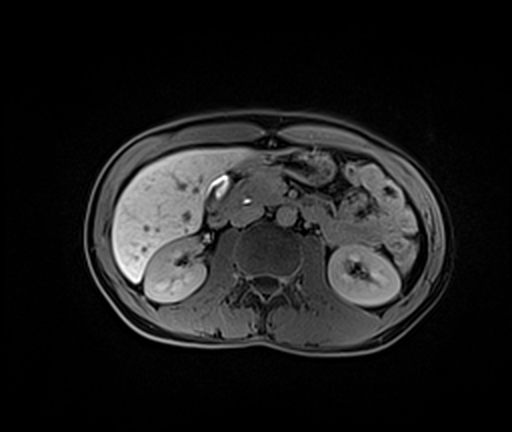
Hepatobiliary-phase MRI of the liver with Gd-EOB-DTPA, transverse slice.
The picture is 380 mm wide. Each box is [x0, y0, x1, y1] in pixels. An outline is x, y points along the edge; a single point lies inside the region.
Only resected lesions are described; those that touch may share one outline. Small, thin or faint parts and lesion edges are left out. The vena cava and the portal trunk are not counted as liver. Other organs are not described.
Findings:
- Liver: outline 236,148 247,150 247,155 223,171 214,173 209,180 199,227 158,247 147,260 141,279 132,281 118,265 112,243 116,208 128,184 144,168 168,156 192,150
- Right paraspinal musculature: [160, 290, 261, 337]
- Left paraspinal musculature: [272, 308, 377, 345]
No resected lesion lies on this slice.